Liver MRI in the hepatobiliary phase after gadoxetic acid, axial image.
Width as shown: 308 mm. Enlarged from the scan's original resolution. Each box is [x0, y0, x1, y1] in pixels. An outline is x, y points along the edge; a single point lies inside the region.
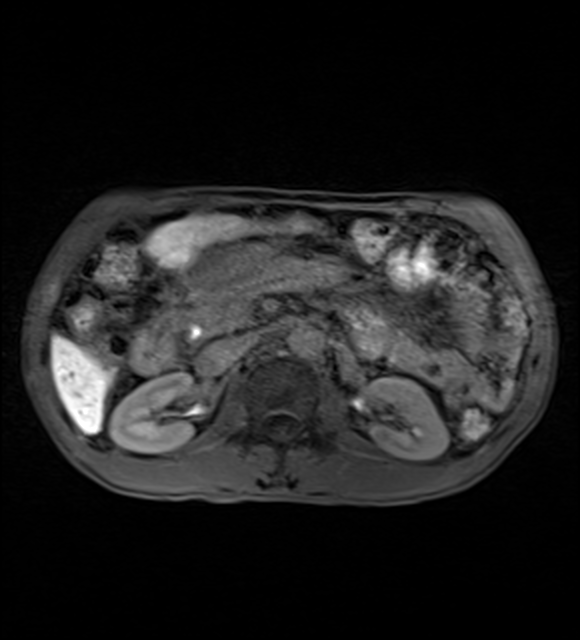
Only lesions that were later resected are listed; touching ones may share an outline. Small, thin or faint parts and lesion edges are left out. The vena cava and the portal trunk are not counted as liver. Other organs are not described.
Liver: box [52, 338, 107, 433] and outline 214,216 233,216 245,224 245,229 194,247 183,263 173,267 158,263 148,251 148,240 162,226 186,218. The right paraspinal musculature lies at (223, 468). The left paraspinal musculature is seen at (314, 473).
This slice passes through no resected lesion.